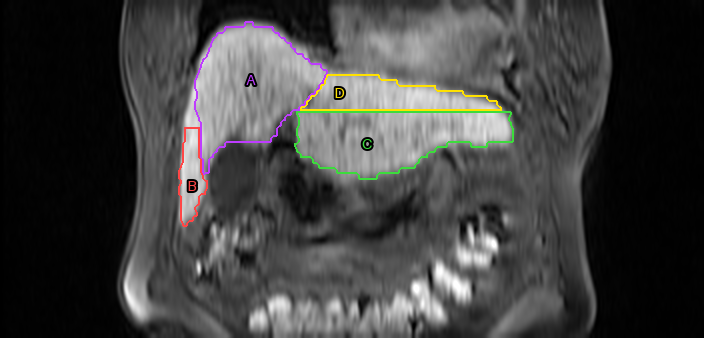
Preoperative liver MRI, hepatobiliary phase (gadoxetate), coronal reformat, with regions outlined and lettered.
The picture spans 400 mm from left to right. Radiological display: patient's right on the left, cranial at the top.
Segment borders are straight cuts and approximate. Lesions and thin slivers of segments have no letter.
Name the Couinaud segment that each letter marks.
A: segment 4
B: segment 5
C: segment 3
D: segment 2